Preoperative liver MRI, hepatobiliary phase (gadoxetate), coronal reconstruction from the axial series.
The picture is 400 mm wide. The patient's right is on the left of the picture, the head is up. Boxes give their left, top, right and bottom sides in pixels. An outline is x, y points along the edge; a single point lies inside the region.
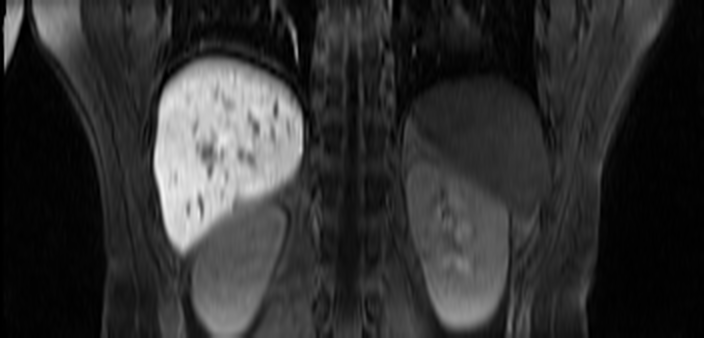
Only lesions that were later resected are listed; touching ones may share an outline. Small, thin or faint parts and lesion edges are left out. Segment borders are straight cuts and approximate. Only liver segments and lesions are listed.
Segment VI lies at (196, 190). Segment VII lies at (215, 105).
This slice passes through no resected lesion.